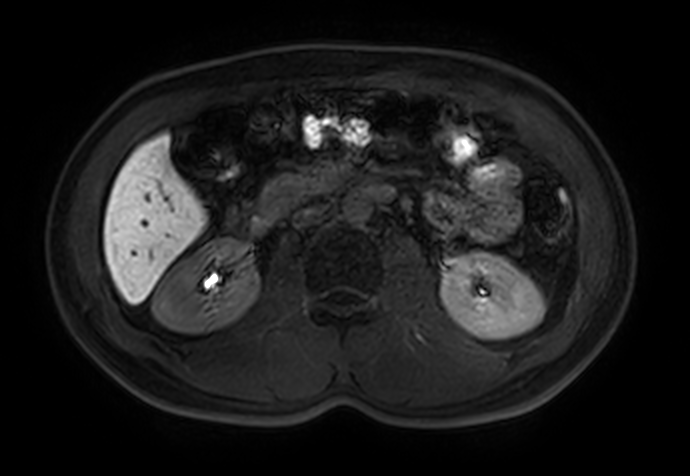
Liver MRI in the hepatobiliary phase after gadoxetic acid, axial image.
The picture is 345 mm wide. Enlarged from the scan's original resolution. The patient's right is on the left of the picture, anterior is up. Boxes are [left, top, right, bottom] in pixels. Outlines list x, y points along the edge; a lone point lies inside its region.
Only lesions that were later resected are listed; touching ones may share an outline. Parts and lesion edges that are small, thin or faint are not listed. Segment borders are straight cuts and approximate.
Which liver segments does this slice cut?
Segments V and VI.
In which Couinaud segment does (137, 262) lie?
Segment VI.
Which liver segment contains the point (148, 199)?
Segment V.